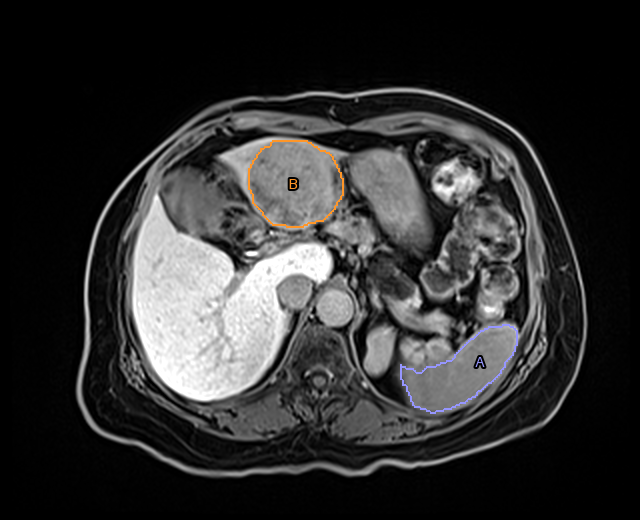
Gadoxetic acid (Gd-EOB-DTPA) enhanced liver MRI, hepatobiliary phase, axial image, with regions outlined and lettered.
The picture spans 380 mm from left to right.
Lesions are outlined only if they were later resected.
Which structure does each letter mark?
A: spleen
B: liver lesion (later resected)